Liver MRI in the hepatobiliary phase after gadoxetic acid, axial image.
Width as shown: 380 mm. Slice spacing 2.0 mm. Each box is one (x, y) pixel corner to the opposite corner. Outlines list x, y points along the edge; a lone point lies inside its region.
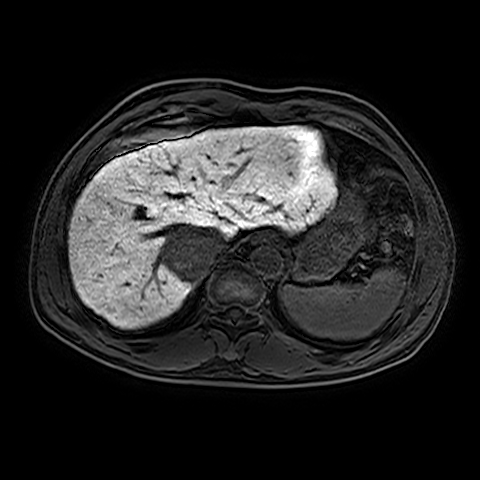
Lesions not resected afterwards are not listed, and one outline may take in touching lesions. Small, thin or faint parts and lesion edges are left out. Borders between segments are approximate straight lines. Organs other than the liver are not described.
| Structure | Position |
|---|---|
| segment I | outline 212,215 214,215 219,218 222,218 230,222 234,223 238,226 238,229 233,235 231,236 227,236 219,229 208,224 204,224 204,221 206,217 208,216 211,216 |
| segment II | outline 282,126 299,126 316,133 321,162 329,172 335,188 332,203 317,219 292,231 274,223 239,227 232,221 212,214 196,135 210,130 |
| segment IV | outline 194,136 211,211 211,215 205,218 181,199 186,198 186,193 168,190 125,157 163,142 |
| segment VII | outline 207,230 210,230 219,252 213,258 206,273 188,287 180,304 172,312 155,321 132,328 115,325 85,303 76,288 70,256 |
| segment VIII | outline 121,157 169,191 164,193 169,199 181,200 202,216 203,224 209,229 69,255 71,221 79,198 103,167 |
| hepatic lesion | outline 181,228 191,228 203,234 214,247 215,254 209,268 195,281 181,281 162,262 162,251 169,236; in segment VII; measuring 44 mm on this slice; hypointense relative to the liver |